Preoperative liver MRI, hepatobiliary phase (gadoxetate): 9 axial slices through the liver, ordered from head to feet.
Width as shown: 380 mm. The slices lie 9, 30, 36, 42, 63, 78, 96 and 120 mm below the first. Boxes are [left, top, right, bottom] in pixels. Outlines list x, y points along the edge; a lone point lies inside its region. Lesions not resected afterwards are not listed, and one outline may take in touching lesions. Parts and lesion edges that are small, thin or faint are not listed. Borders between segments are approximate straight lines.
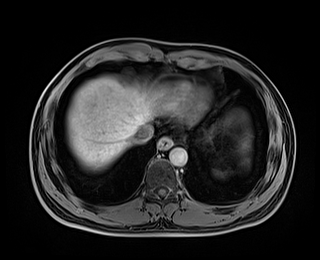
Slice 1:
Cuts segments II, IV, VII and VIII.
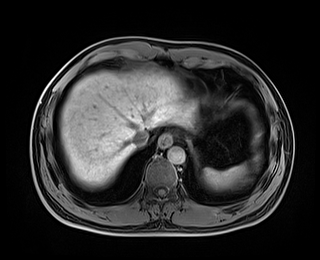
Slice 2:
Cuts segments II, IV, VII and VIII.
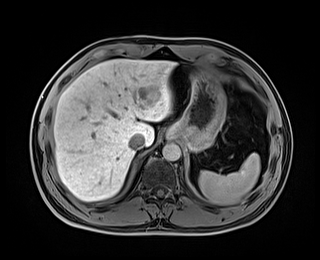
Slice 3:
Cuts segments I, II, IV, VII and VIII. Lesion at [138, 84, 161, 110], in segment II, longest diameter 35 mm here.
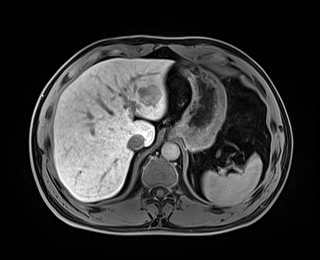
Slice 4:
Cuts segments I, II, IV, VII and VIII. Lesion at [137, 84, 161, 108], lying in segment II, measuring 31 mm on this slice.
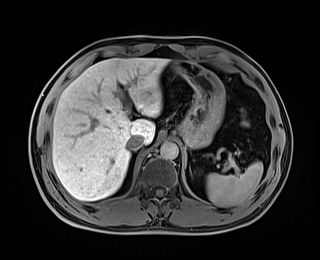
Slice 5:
Cuts segments I, III, IV, VII and VIII. Lesion at [134, 86, 160, 106], in segment III, longest diameter 32 mm here.
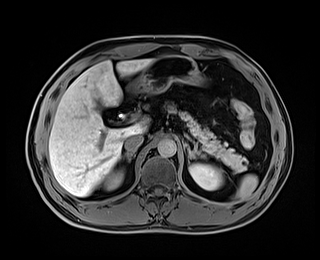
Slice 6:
Cuts segments I, III, IV, V and VI.
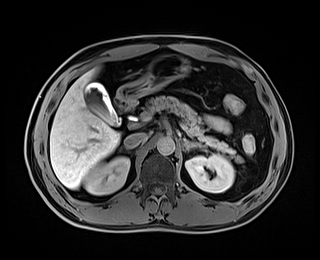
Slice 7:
Cuts segments IV, V and VI.
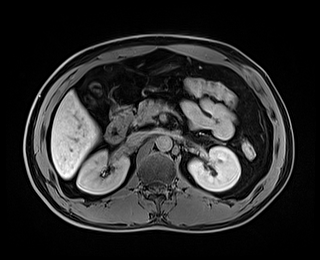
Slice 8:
Cuts segments V and VI.
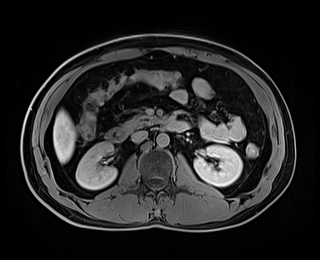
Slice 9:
Cuts the liver.
Impression: lesion in segment II, extending into segment III, up to 35 mm across; later resected. Pathology result on record: hepatocellular carcinoma. Pathology of the surrounding liver: fibrosis or cirrhosis.